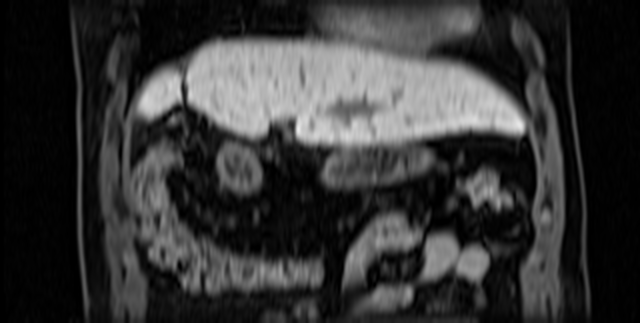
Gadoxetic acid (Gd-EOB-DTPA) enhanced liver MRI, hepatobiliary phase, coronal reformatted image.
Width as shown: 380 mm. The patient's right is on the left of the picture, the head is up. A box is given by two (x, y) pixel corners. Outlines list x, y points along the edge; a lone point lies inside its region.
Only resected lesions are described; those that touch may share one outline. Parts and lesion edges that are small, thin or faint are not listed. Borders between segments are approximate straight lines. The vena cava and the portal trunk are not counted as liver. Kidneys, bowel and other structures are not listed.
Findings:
- Liver: outline (209, 40) (318, 40) (320, 45) (368, 45) (415, 61) (457, 61) (503, 92) (523, 129) (445, 130) (399, 145) (308, 145) (296, 139) (292, 115) (271, 120) (264, 135) (237, 135) (202, 110) (193, 110) (186, 95) (160, 115) (143, 115) (142, 92) (152, 77) (160, 71) (186, 76) (196, 51)
No lesion that was later resected is cut by this slice.